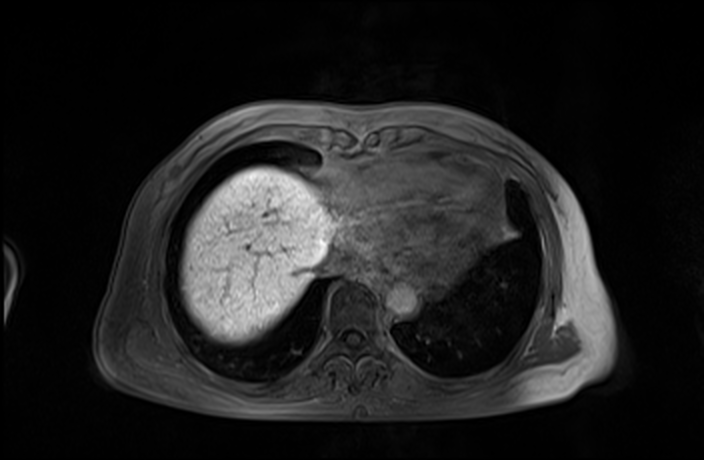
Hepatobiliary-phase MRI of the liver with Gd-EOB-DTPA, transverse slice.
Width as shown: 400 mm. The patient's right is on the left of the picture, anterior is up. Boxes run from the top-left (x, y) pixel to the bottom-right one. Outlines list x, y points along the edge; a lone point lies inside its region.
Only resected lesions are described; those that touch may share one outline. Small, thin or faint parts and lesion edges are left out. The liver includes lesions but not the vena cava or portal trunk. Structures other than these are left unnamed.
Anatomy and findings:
- Liver: (184, 166) to (333, 339)
This slice passes through no resected lesion.